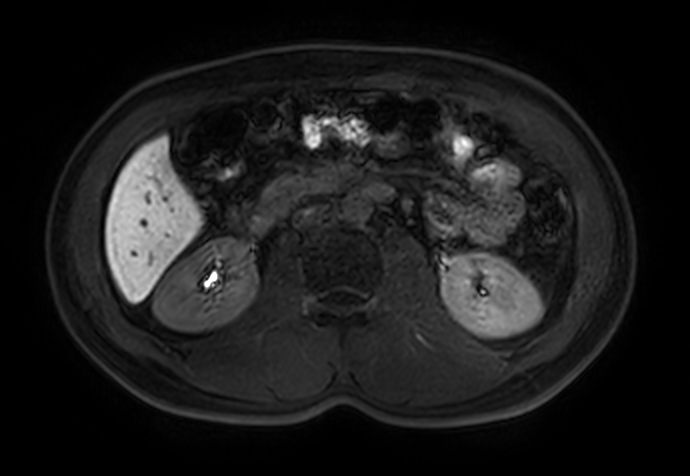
Preoperative liver MRI, hepatobiliary phase (gadoxetate), axial slice.
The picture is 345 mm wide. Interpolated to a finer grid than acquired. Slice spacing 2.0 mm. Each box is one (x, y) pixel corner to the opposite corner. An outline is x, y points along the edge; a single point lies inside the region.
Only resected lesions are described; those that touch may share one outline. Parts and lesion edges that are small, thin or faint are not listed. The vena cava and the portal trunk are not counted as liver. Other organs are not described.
The liver occupies (106, 138) to (199, 301). The right back muscle group (paraspinal) lies at (186, 322) to (335, 397). The left back muscle group (paraspinal) is seen at (348, 320) to (501, 401).